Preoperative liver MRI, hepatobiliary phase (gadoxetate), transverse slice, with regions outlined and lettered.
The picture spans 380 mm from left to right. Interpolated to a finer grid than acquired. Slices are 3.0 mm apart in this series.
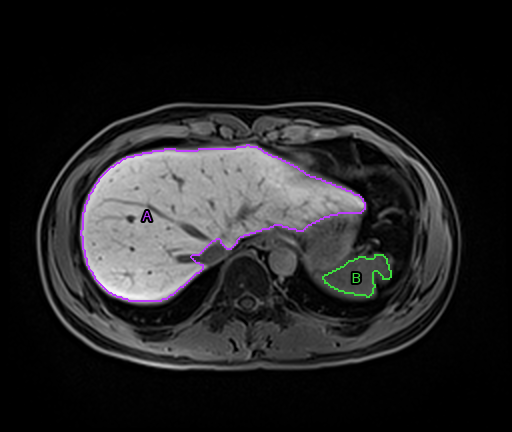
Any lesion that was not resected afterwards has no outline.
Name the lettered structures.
A: liver
B: spleen